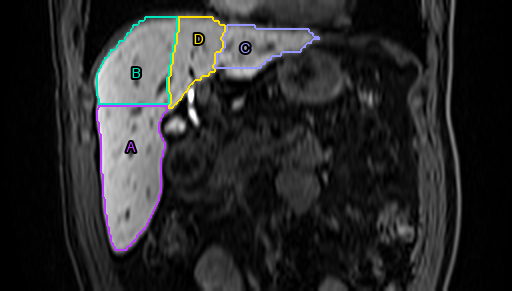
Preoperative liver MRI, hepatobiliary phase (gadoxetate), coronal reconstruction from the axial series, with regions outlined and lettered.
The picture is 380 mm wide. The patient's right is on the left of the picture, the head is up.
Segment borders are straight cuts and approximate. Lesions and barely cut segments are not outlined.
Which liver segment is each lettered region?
A: segment V (right anterior section, inferior)
B: segment VIII (right anterior section, superior)
C: segment II (left lateral section, superior)
D: segment IV (left medial section)